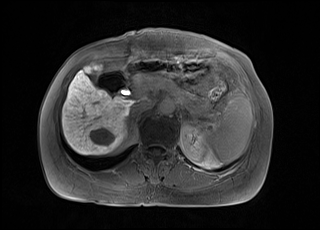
Preoperative liver MRI, hepatobiliary phase (gadoxetate), axial image.
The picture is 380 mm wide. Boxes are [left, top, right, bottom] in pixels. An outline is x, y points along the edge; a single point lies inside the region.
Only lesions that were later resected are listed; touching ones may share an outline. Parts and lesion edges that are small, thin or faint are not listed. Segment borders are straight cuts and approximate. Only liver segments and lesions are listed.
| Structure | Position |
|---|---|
| segment V | outline 80,71 84,73 96,89 104,91 112,99 120,98 127,101 129,104 128,109 63,114 62,110 67,98 69,86 |
| segment VI | outline 121,110 128,110 124,118 125,135 112,149 99,153 81,153 75,150 67,141 62,126 63,115 |
| lesion | outline 102,127 107,129 114,135 115,138 115,139 107,146 98,145 94,143 89,135 91,130 95,130; located in segment VI; longest diameter 32 mm here; darker than the surrounding parenchyma |